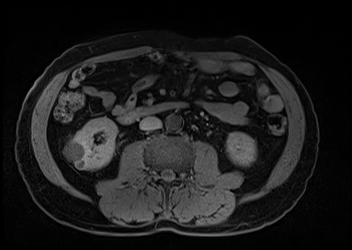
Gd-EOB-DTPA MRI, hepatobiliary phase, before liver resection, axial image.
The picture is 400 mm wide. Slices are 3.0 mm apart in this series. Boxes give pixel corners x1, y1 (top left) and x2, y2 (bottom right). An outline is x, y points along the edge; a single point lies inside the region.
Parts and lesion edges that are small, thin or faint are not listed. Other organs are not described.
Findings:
- Right paraspinal muscle group: x1=102 y1=187 x2=160 y2=221
- Left paraspinal muscle group: x1=173 y1=190 x2=234 y2=223